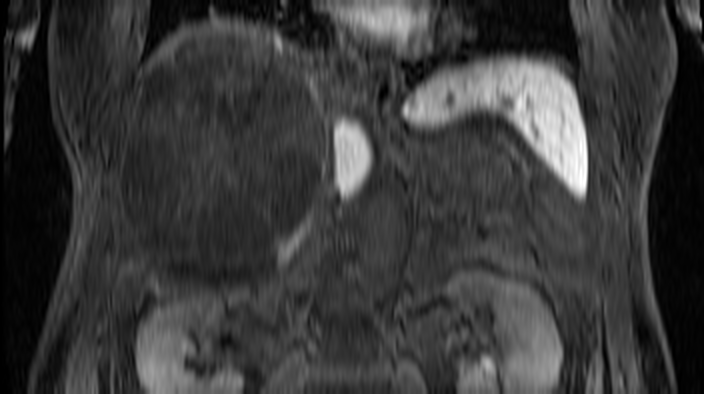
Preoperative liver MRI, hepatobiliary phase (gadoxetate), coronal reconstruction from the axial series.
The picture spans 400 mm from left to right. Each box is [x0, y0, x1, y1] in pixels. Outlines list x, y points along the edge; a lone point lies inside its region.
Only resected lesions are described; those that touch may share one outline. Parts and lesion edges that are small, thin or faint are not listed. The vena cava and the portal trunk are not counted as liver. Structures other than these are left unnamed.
{"liver": "box [116, 25, 331, 301] and box [334, 117, 371, 202] and outline 503,55 544,55 547,62 558,62 571,81 587,130 589,177 582,202 574,201 562,180 546,170 530,143 522,140 520,130 498,110 475,110 472,116 451,116 448,122 402,121 408,93 418,92 427,80 434,80 447,68 500,62", "spleen": "outline 533,179 550,179 551,183 557,186 555,195 562,197 565,203 570,203 571,207 577,210 578,251 562,250 560,235 556,232 552,220 552,204 548,201 548,192 542,184 533,184", "lesion": "[118, 31, 329, 301]; longest diameter 158 mm here; darker than the surrounding parenchyma"}